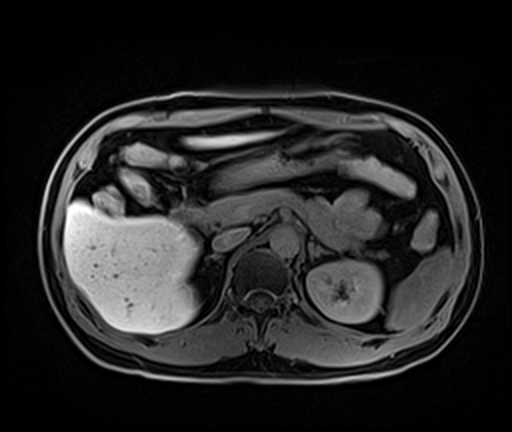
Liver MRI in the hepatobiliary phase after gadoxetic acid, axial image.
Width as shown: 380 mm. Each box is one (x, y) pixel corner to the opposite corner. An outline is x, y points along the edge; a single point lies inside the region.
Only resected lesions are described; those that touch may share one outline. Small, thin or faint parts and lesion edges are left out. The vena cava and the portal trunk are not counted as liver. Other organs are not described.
Anatomy and findings:
- Liver: (66, 202) to (199, 331) and (174, 130) to (279, 151)
- Spleen: outline 444,250 449,252 449,269 445,274 443,289 427,313 401,329 388,329 386,322 390,319 396,292 428,260